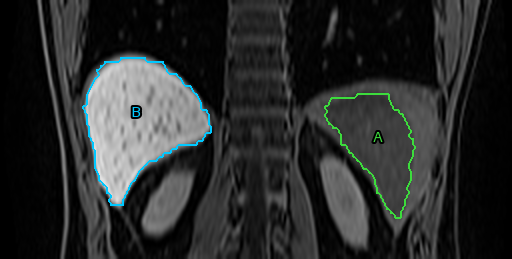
Gadoxetic acid (Gd-EOB-DTPA) enhanced liver MRI, hepatobiliary phase, coronal reformatted image, with regions outlined and lettered.
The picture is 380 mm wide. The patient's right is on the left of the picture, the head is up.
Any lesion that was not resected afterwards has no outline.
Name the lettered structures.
A: spleen
B: liver